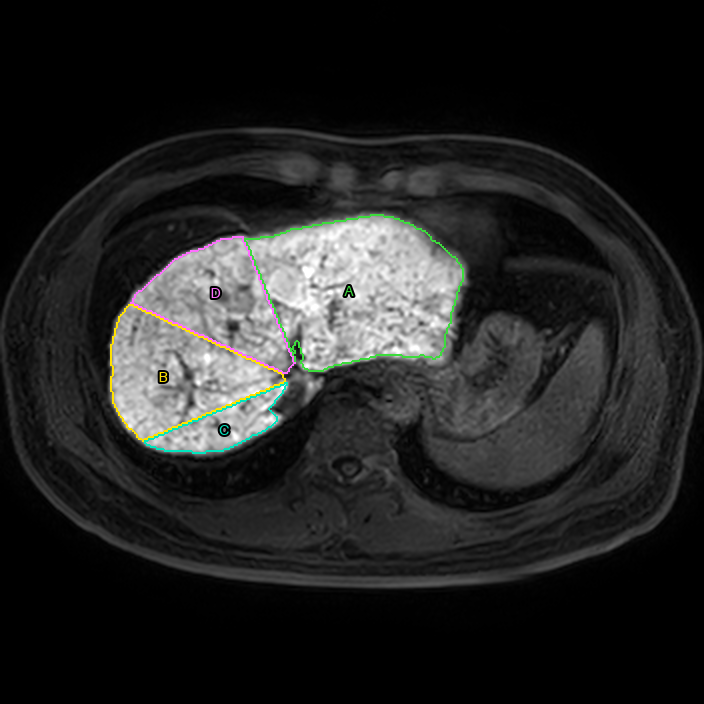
Preoperative liver MRI, hepatobiliary phase (gadoxetate), axial slice, with lettered outlines.
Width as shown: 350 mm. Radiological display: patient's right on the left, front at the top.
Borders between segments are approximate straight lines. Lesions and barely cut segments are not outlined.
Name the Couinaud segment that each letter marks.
A: Couinaud segment II
B: Couinaud segment VIII
C: Couinaud segment VII
D: Couinaud segment IV